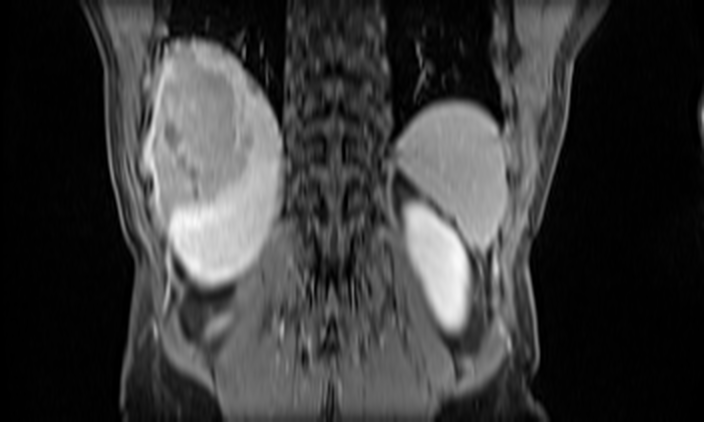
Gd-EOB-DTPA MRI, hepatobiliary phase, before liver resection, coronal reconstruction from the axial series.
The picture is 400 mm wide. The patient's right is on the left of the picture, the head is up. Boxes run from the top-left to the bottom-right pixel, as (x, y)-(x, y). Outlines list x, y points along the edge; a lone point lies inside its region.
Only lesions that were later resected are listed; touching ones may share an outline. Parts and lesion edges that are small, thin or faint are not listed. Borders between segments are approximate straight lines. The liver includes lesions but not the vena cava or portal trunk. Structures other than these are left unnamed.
The liver lies at (138, 37)-(281, 284). The spleen occupies (404, 106)-(501, 242). Liver lesion: (146, 42)-(279, 215), lying in segment 7, 106 mm across on this slice.